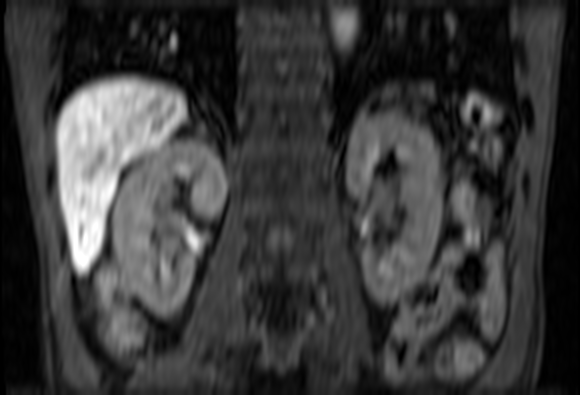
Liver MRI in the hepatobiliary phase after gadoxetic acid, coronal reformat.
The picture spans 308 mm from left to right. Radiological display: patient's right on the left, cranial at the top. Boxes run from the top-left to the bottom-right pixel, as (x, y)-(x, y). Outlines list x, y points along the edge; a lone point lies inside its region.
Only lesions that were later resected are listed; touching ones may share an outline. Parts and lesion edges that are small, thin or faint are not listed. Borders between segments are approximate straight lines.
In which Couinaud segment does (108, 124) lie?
Segment VII (right posterior section, superior).
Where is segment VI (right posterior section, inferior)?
(58, 165)-(121, 269).
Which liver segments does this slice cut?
Segments VI and VII.
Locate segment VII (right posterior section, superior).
(58, 79)-(185, 164).